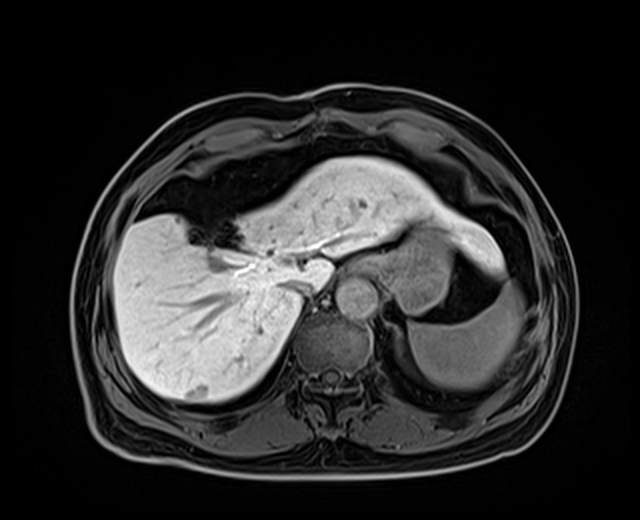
Gadoxetic acid (Gd-EOB-DTPA) enhanced liver MRI, hepatobiliary phase, axial image.
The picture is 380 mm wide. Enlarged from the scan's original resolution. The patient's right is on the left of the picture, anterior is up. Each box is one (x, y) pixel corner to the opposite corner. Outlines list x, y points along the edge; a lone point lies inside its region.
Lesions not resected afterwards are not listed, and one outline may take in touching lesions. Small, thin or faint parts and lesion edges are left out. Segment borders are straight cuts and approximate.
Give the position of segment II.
Outline 334,158 377,158 411,172 446,210 479,226 491,236 501,252 501,269 486,269 452,237 445,225 433,217 410,219 385,239 339,257 320,255 304,178 314,168.
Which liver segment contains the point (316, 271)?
Segment I.
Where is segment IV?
Outline 302,180 319,253 304,255 293,265 286,265 246,245 238,222 252,212 279,202.
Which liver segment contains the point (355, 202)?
Segment II.
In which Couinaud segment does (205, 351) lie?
Segment VII.
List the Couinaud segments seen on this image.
Segments I, II, IV, VII and VIII.